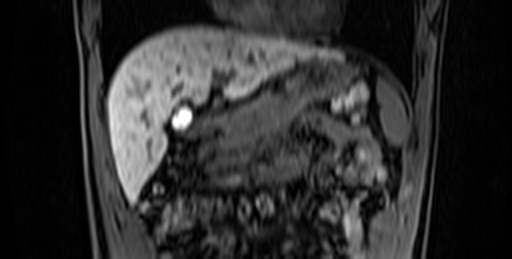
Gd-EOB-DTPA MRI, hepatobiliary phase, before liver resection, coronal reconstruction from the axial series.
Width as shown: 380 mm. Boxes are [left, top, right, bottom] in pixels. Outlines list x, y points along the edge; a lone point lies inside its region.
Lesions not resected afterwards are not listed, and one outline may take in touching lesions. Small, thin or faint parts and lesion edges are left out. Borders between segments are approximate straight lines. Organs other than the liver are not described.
Segment II is seen at (254, 56). Segment III: (239, 86). Segment IV lies at (200, 52). Segment V lies at (136, 119). Segment VIII: (148, 69).
No lesion that was later resected is cut by this slice.